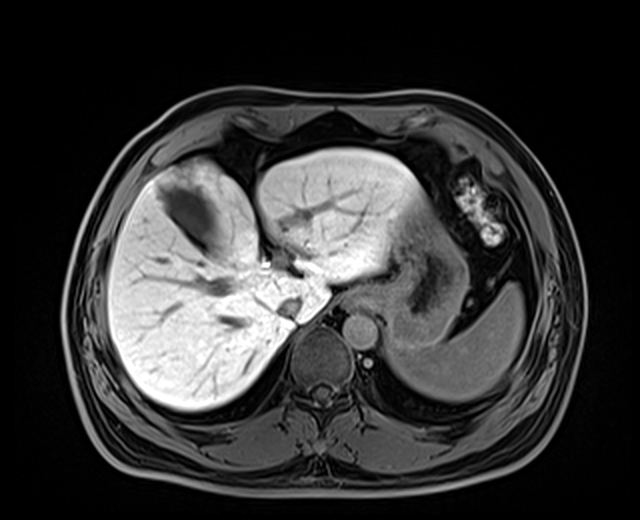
Gadoxetic acid (Gd-EOB-DTPA) enhanced liver MRI, hepatobiliary phase, axial image.
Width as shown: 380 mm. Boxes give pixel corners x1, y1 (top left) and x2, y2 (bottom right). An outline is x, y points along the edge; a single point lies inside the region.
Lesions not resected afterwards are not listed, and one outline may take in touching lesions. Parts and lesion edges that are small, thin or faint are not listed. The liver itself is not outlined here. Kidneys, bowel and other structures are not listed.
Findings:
- Spleen: outline 508,286 513,286 521,296 521,331 515,351 483,389 463,395 436,393 412,381 394,363 394,354 435,352 457,342 482,321 484,314 496,305